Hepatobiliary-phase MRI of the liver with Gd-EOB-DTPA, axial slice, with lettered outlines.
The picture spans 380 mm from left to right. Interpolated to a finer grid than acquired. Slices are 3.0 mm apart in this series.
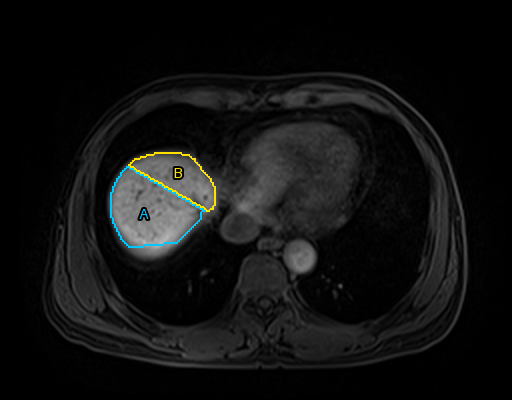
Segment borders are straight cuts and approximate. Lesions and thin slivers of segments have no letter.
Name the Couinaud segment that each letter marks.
A: segment VIII (right anterior section, superior)
B: segment IV (left medial section)